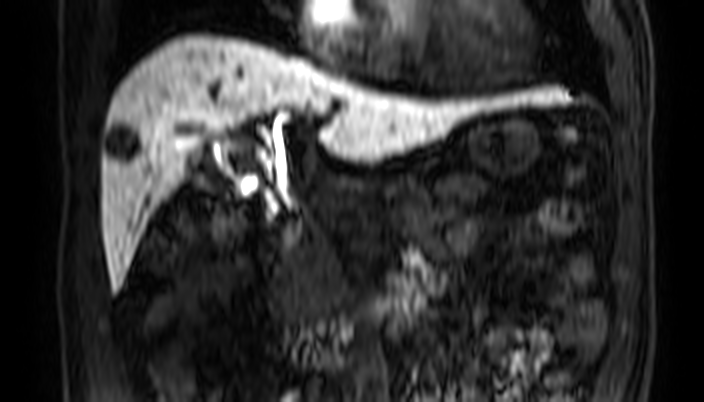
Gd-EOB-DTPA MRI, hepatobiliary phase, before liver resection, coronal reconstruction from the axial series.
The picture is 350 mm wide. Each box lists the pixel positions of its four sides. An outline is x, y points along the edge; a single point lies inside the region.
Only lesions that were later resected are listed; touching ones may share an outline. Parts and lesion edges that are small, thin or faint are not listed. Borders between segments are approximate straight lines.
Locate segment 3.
Outline (331, 124) (451, 127) (424, 144) (412, 144) (380, 160) (351, 160) (349, 156) (337, 156) (324, 143) (322, 133).
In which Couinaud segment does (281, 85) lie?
Segment 4.
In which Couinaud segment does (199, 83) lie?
Segment 8.
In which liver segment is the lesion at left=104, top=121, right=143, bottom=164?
Segment 5.
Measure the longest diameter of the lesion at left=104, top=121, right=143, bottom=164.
About 24 mm.
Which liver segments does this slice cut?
Segments 2, 3, 4, 5 and 8.
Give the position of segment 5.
Outline (107, 132) (193, 133) (191, 143) (195, 145) (186, 148) (181, 157) (179, 195) (159, 196) (151, 206) (151, 219) (147, 222) (151, 227) (143, 230) (133, 256) (127, 258) (117, 288) (112, 288) (104, 227) (102, 157).
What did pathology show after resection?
Hepatocellular carcinoma.